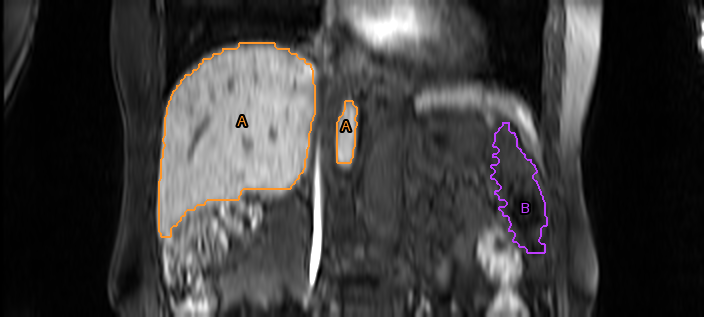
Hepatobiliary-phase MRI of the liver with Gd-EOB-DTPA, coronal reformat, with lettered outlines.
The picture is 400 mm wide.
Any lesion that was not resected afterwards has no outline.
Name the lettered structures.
A: liver
B: spleen